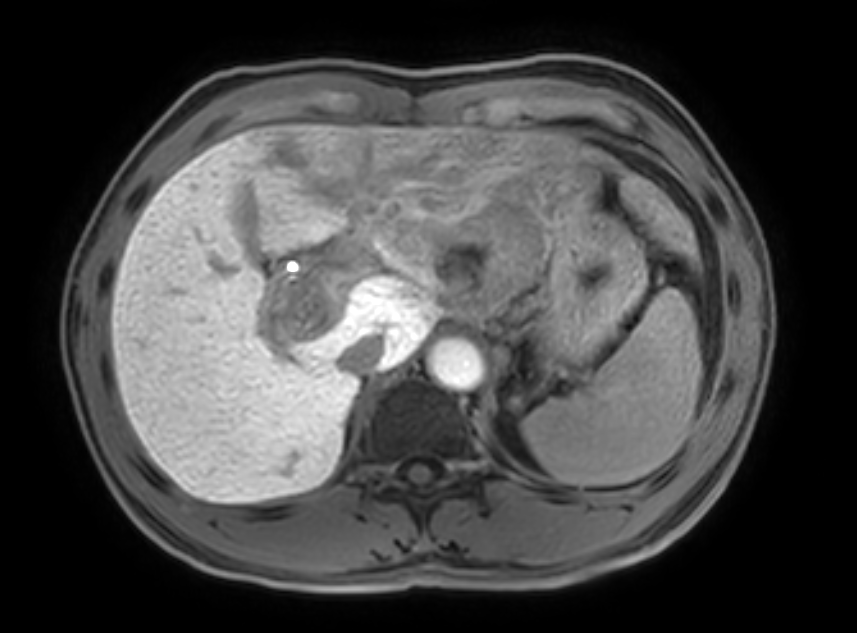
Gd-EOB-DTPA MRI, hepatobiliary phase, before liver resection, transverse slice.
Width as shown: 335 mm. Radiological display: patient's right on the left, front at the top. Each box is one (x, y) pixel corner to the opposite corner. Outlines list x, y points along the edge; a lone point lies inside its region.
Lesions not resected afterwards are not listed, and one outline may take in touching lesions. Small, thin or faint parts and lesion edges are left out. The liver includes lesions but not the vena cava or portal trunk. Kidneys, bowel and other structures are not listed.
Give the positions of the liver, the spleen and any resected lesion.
The liver is seen at outline 266,126 580,139 671,197 701,270 654,249 615,173 521,299 463,323 387,266 368,226 281,253 240,199 229,219 261,278 255,331 274,359 338,329 376,280 409,283 440,317 395,366 375,335 341,352 357,389 321,482 257,502 203,497 131,426 111,295 152,199. The spleen occupies outline 667,292 681,296 689,308 697,354 693,400 674,442 643,470 612,483 580,483 543,466 543,459 524,439 524,420 543,405 592,393 644,322 648,304. Liver lesion 1 is seen at (267, 137) to (305, 170), measuring 16 mm on this slice, hypointense relative to the liver. Liver lesion 2 lies at (369, 190) to (550, 323), 73 mm across on this slice.